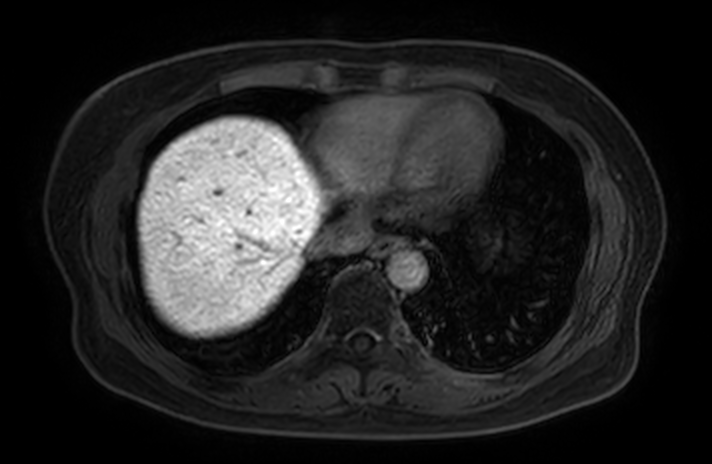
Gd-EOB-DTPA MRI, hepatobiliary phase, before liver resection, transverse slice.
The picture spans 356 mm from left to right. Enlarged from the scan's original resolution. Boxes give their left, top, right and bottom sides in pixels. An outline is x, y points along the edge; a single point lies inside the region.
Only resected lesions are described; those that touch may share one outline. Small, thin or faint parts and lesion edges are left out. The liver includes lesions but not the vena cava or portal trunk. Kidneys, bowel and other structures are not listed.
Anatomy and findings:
- Liver: outline (224, 118) (259, 120) (279, 128) (289, 138) (319, 194) (317, 225) (299, 250) (295, 277) (257, 317) (225, 331) (198, 335) (180, 331) (166, 321) (148, 293) (140, 239) (140, 202) (150, 170) (160, 154) (192, 130)
No lesion that was later resected is cut by this slice.